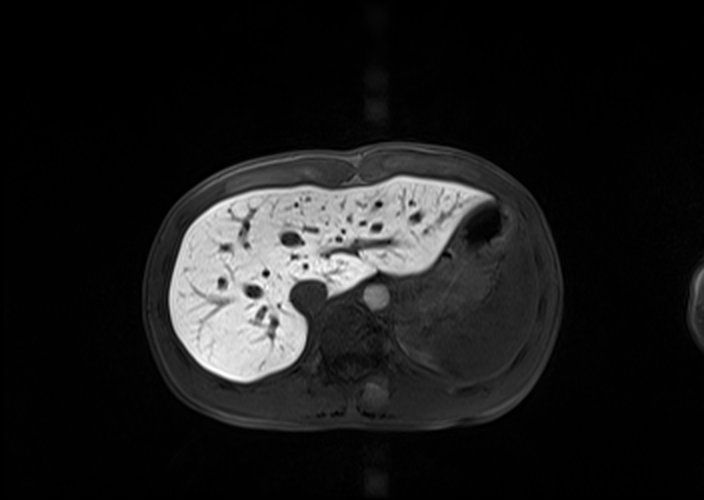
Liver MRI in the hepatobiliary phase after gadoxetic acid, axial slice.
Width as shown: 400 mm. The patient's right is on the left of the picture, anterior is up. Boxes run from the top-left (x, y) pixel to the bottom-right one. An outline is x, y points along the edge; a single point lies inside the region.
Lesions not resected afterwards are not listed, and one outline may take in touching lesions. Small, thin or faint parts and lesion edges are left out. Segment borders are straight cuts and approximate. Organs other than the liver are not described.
Segment I: outline 336,252 347,252 357,256 360,260 367,262 375,270 375,273 360,281 355,287 330,297 328,295 328,286 323,281 316,279 316,268 327,262 330,256. Segment II: (348, 176) to (491, 273). Segment IV lies at outline 298,186 328,190 351,188 347,251 332,253 317,267 310,263 272,191. Segment VII is seen at (170, 278) to (305, 381). Segment VIII lies at outline 250,190 273,192 309,263 315,268 315,279 298,283 291,297 286,297 174,277 172,266 192,222 212,204.